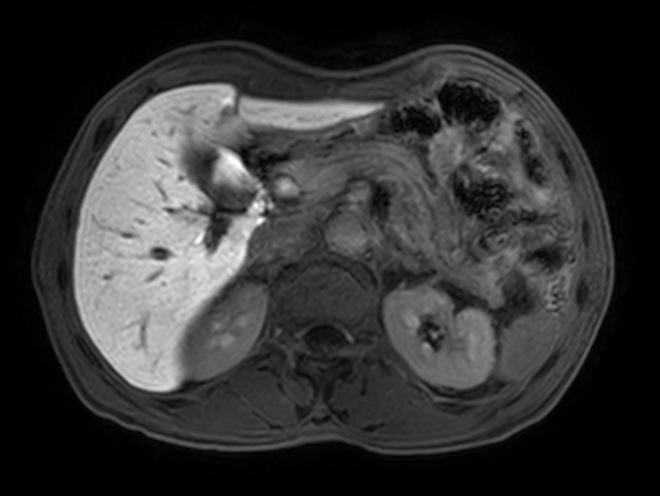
Gd-EOB-DTPA MRI, hepatobiliary phase, before liver resection, axial slice.
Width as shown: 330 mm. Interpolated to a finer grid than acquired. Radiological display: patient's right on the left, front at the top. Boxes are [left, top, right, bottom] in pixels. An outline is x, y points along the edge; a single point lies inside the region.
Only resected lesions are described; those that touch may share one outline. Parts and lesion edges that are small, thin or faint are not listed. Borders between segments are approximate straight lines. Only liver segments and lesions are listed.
Findings:
- Segment III (left lateral section, inferior): [240, 98, 371, 129]
- Segment IV (left medial section): outline 200,84 225,84 233,90 233,103 223,112 227,127 219,137 190,141 176,155 130,119 148,100 176,88
- Segment V (right anterior section, inferior): outline 128,120 175,154 185,177 205,196 205,203 197,208 205,220 203,247 215,250 238,218 249,218 253,220 253,229 245,249 74,265 76,232 86,190 100,160
- Segment VI (right posterior section, inferior): [74, 250, 245, 391]
This slice passes through no resected lesion.